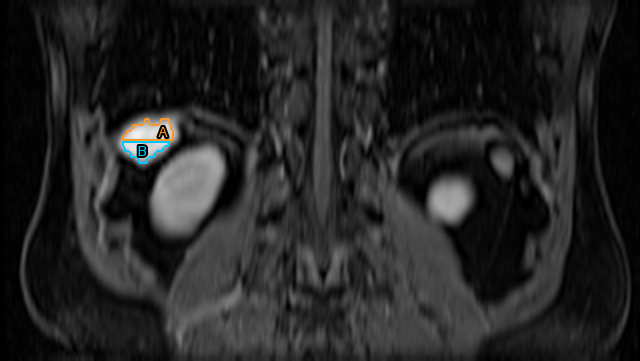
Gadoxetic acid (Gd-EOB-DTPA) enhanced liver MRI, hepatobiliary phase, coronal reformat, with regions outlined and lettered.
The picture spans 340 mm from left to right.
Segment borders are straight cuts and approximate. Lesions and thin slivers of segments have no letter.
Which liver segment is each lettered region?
A: Couinaud segment VII
B: Couinaud segment VI